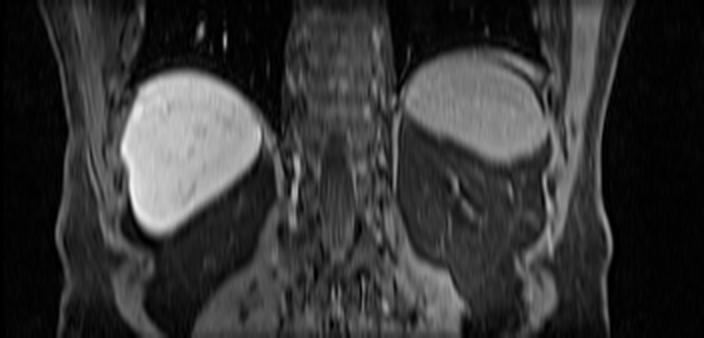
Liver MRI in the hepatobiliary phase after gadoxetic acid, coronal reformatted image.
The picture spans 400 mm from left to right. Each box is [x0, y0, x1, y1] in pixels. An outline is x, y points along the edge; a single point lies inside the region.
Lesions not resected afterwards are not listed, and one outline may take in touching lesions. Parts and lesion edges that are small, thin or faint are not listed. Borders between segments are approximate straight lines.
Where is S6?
[122, 126, 259, 231].
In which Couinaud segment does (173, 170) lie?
S6.
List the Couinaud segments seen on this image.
S6 and S7.